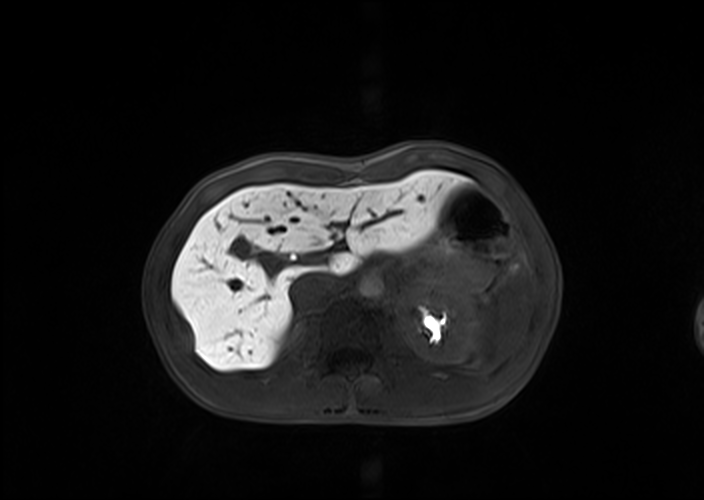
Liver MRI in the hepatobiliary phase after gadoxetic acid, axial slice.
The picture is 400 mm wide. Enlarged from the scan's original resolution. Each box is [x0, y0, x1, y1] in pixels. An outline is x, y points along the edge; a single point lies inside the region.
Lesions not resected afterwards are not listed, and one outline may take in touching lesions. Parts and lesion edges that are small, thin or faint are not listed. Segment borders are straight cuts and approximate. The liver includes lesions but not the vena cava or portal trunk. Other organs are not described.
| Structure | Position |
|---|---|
| liver | outline 420,170 459,172 473,182 455,192 439,218 437,231 425,243 399,253 360,255 361,265 345,275 332,273 327,261 300,275 287,292 293,308 291,323 275,361 269,365 249,371 216,369 194,353 194,334 174,301 172,276 184,238 212,204 248,186 361,188 |
| spleen | outline 512,276 521,276 527,280 529,286 529,315 525,327 521,328 521,333 517,336 517,341 510,343 509,347 500,349 494,343 496,302 500,301 502,288 508,285 508,280 |
| right paraspinal muscle group (erector spinae) | (289, 396) |
| left paraspinal muscle group (erector spinae) | (419, 396) |
No lesion that was later resected is cut by this slice.